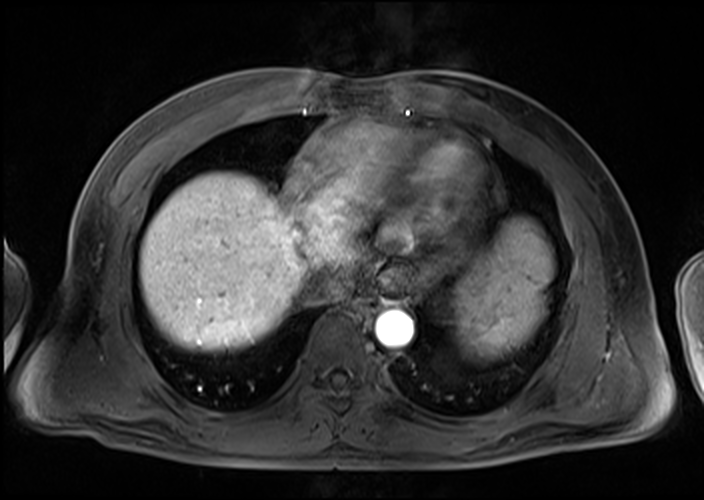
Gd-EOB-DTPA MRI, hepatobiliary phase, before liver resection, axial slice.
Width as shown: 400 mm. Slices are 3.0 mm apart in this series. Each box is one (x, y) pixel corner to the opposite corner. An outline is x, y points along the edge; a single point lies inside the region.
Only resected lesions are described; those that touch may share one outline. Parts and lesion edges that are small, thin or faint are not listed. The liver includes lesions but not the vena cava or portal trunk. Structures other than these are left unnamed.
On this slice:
- Liver: outline 206,174 235,174 255,182 287,222 293,236 293,255 299,266 297,285 277,321 261,335 237,345 202,347 176,341 160,327 142,285 142,246 152,220 178,190
No lesion that was later resected is cut by this slice.